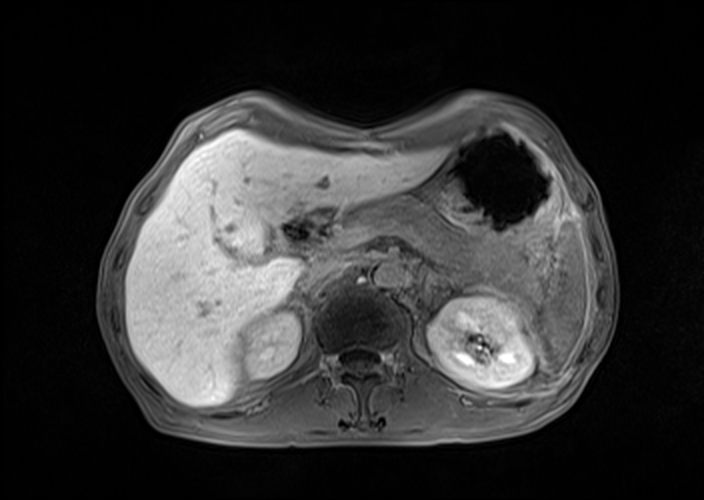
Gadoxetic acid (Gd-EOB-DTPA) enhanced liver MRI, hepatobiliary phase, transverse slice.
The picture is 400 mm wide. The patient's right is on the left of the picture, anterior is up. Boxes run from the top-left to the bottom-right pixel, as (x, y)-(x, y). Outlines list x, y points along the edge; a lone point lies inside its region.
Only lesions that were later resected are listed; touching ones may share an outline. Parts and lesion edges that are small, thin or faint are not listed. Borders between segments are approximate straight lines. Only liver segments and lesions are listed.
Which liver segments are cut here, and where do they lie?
Couinaud segment III lies at outline (440, 144) (455, 144) (455, 147) (423, 183) (409, 191) (392, 195) (391, 199) (353, 207) (316, 207) (314, 211) (316, 150) (334, 154) (395, 154) (406, 150) (421, 152). Couinaud segment IV occupies outline (230, 130) (251, 130) (290, 146) (309, 146) (313, 150) (313, 211) (285, 225) (266, 225) (236, 160) (232, 159) (220, 135). Couinaud segment V is seen at outline (216, 136) (223, 138) (265, 224) (261, 226) (265, 242) (265, 249) (259, 254) (261, 261) (295, 258) (301, 262) (301, 271) (287, 287) (128, 325) (126, 274) (140, 228) (144, 227) (152, 208) (166, 195) (172, 176) (188, 154). Couinaud segment VI is seen at outline (288, 286) (293, 287) (275, 309) (254, 317) (237, 332) (233, 352) (237, 381) (231, 399) (221, 405) (188, 405) (176, 399) (138, 361) (130, 347) (128, 326) (132, 324).